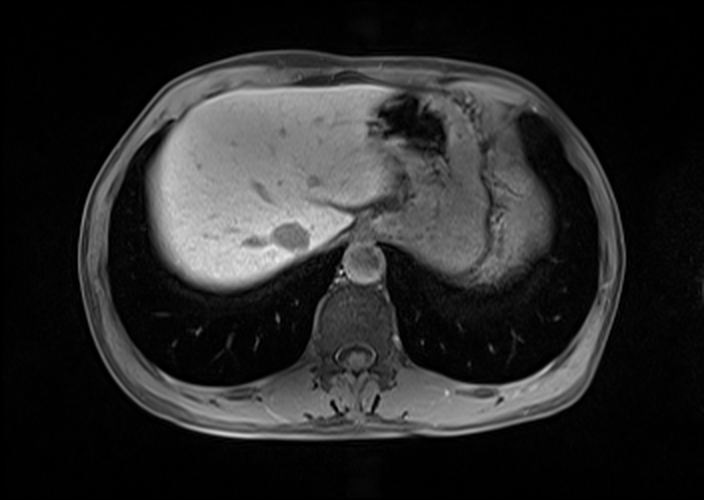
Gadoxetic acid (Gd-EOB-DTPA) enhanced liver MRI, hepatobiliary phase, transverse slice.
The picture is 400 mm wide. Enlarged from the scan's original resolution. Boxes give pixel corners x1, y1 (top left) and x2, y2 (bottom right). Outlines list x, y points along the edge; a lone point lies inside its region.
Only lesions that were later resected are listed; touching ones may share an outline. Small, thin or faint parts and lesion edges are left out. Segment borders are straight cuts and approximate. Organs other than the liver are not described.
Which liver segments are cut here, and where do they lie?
S1 is seen at outline 310,200 323,200 324,204 355,219 319,247 308,247 308,232 294,220 300,206. S2 is seen at outline 338,84 369,84 391,90 389,97 371,112 371,121 367,122 367,141 383,166 385,181 377,195 357,207 316,197 304,88. S4 occupies outline 258,88 303,88 317,199 304,201 295,219 282,209 194,107 234,90. S7 is seen at outline 268,238 284,250 291,250 289,257 263,277 243,285 204,287 192,283 176,271 176,264 168,257 170,252. S8 is seen at outline 194,108 293,223 276,227 267,239 166,253 162,242 156,239 152,217 152,210 156,208 148,186 152,166 166,140.
No lesion that was later resected is cut by this slice.